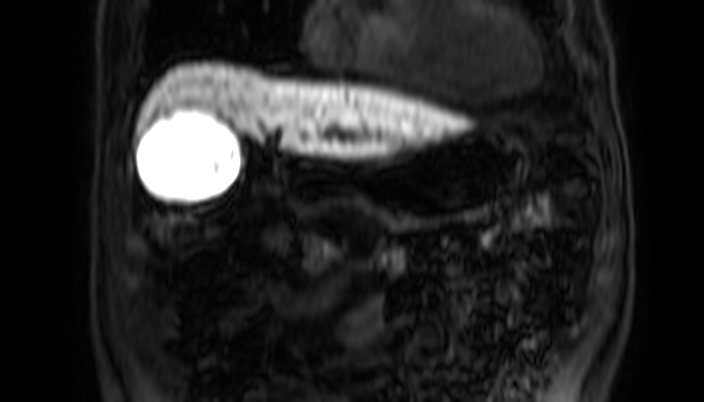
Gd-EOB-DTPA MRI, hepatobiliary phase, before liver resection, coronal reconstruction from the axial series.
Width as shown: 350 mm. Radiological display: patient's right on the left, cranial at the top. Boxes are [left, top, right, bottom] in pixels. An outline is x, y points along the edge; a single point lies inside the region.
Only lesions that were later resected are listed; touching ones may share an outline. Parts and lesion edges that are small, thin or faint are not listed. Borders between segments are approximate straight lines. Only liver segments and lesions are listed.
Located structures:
- S2: [298, 84, 469, 124]
- S3: [282, 124, 469, 160]
- S4: [160, 64, 313, 136]
This slice passes through no resected lesion.